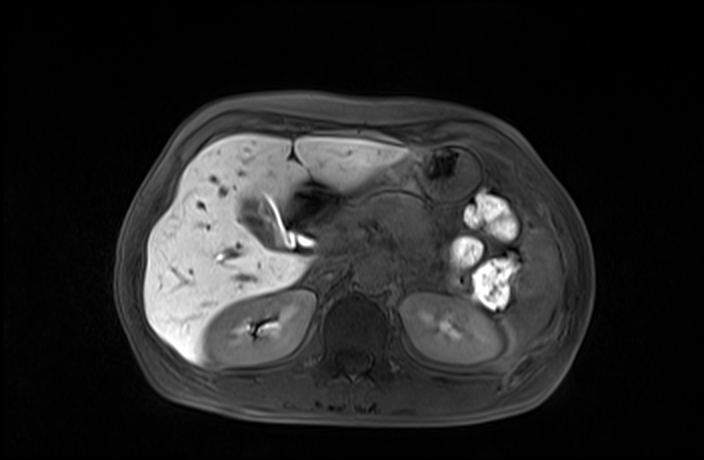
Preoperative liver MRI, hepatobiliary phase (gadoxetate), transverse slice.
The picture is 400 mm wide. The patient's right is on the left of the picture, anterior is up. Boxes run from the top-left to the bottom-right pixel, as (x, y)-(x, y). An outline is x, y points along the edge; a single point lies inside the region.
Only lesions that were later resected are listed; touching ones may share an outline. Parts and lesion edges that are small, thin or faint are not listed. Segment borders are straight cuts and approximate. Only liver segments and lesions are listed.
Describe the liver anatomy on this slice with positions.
Couinaud segment III: (292, 136)-(405, 191). Couinaud segment IV is seen at outline (244, 134) (285, 138) (289, 142) (289, 153) (285, 157) (305, 168) (305, 181) (287, 197) (276, 201) (267, 187) (244, 191) (202, 153) (220, 140). Couinaud segment V is seen at outline (198, 154) (207, 156) (243, 190) (237, 194) (237, 223) (264, 250) (305, 258) (307, 263) (301, 275) (146, 273) (150, 232) (174, 203) (180, 180). Couinaud segment VI is seen at outline (146, 274) (299, 277) (291, 285) (244, 297) (224, 307) (205, 332) (205, 361) (192, 363) (152, 329) (144, 309).